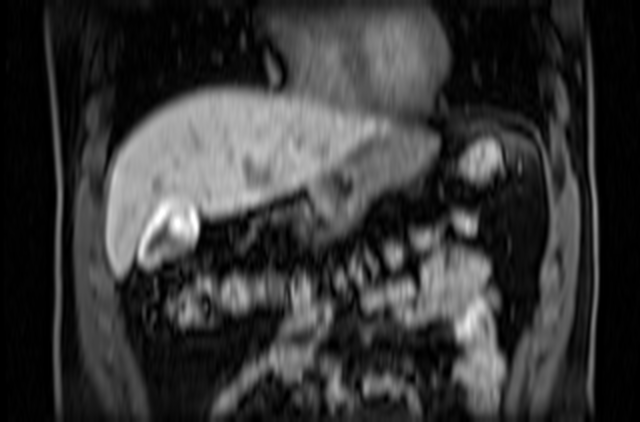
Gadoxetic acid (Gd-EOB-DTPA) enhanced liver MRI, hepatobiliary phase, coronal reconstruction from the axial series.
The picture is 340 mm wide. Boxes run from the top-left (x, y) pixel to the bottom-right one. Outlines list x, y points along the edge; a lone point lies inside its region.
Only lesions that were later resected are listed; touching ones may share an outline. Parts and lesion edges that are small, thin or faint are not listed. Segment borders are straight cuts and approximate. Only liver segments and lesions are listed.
{"Couinaud segment II": "outline 290,99 314,99 317,106 330,106 333,112 370,112 373,119 386,119 391,130 384,137 365,137 363,143 355,144 338,164 327,164 324,170 270,170 276,163 278,146 286,136", "Couinaud segment III": "outline 269,171 316,171 317,176 309,177 306,184 295,184 292,190 275,190 272,197 263,197", "Couinaud segment IV": "outline 223,86 289,99 285,136 259,202 225,210 222,217 207,217 198,203 154,203 154,113 191,92 220,92", "Couinaud segment V": "outline 110,191 151,191 153,199 149,215 141,225 129,268 123,269 120,276 112,268 106,248", "Couinaud segment VIII": "outline 147,119 153,119 151,126 153,146 151,190 110,190 118,153 124,150 129,138 132,138 134,133 140,130 140,126 144,125"}